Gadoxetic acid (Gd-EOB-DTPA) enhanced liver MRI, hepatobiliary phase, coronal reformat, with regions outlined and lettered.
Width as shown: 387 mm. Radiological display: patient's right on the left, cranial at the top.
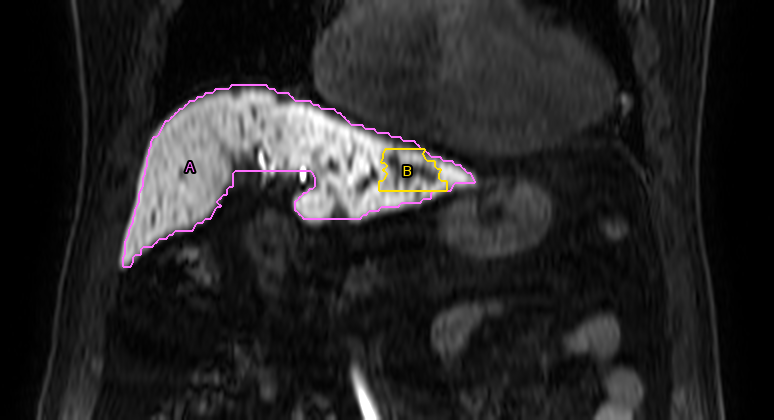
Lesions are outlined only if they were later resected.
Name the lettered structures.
A: liver
B: lesion (later resected)